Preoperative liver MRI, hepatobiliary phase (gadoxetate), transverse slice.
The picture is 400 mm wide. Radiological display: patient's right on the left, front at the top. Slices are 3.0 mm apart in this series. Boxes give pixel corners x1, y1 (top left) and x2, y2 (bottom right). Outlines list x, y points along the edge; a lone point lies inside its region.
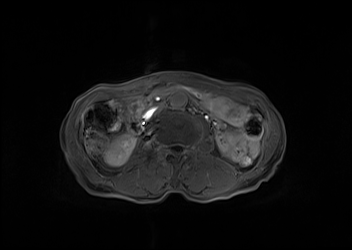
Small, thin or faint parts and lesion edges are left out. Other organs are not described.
{"right paraspinal muscle group (erector spinae)": "(153, 178)", "left paraspinal muscle group (erector spinae)": "(211, 181)"}